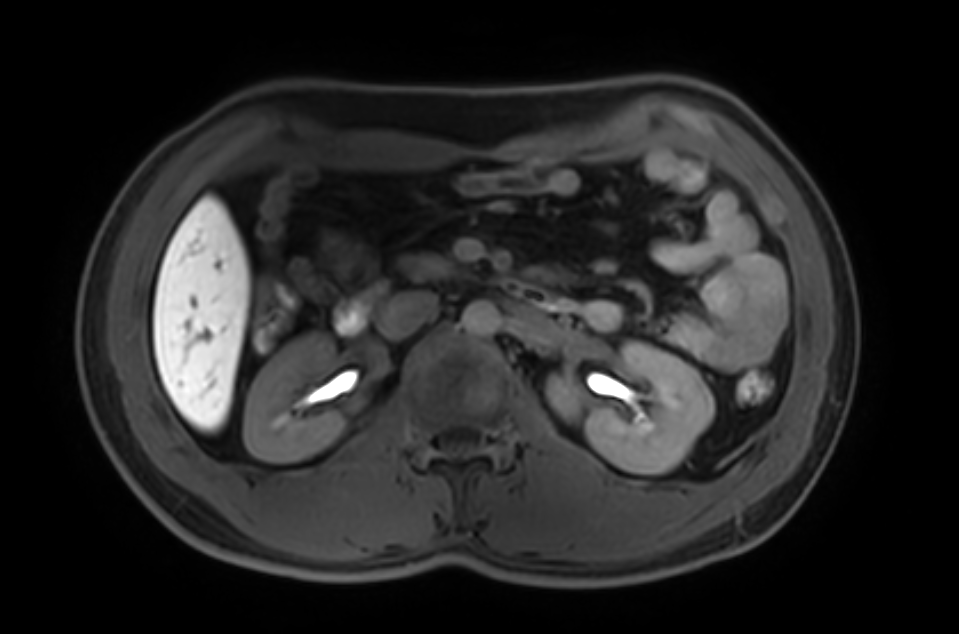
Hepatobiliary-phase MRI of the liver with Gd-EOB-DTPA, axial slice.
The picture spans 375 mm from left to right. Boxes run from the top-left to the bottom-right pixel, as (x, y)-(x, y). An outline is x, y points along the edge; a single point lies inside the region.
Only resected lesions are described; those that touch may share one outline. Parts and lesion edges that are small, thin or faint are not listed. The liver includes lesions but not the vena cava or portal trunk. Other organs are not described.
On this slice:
- Liver: outline (203, 198) (223, 205) (248, 267) (248, 302) (230, 405) (214, 428) (196, 426) (178, 410) (155, 355) (155, 299) (162, 264) (180, 223)
- Right back muscle group (paraspinal): outline (370, 466) (401, 466) (418, 477) (447, 479) (451, 517) (447, 524) (440, 515) (435, 518) (431, 542) (424, 549) (391, 545) (383, 554) (313, 549) (276, 531) (253, 503) (256, 488) (272, 475) (316, 475)
- Left back muscle group (paraspinal): outline (530, 452) (585, 475) (598, 475) (605, 484) (673, 495) (684, 504) (684, 515) (662, 535) (618, 551) (541, 554) (528, 549) (507, 554) (487, 542) (484, 530) (493, 518) (473, 519) (468, 498) (475, 486) (513, 477) (528, 462)
This slice passes through no resected lesion.